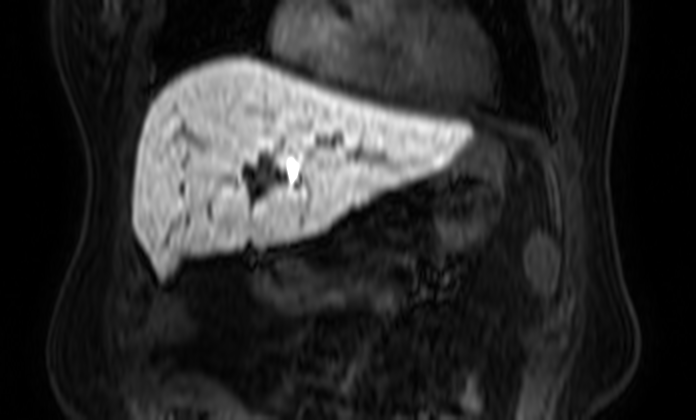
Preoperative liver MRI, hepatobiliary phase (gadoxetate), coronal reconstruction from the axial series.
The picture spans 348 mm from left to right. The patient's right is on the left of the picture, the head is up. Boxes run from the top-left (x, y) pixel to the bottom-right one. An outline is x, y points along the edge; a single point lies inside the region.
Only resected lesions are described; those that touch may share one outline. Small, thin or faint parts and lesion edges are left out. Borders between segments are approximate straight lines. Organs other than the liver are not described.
Findings:
- Segment II: (288, 88) to (471, 159)
- Segment III: outline 288,160 445,162 426,175 379,187 318,235 255,247 246,239 252,208 266,194 269,184 280,184 288,178 288,173 282,170
- Segment IV: outline 225,56 256,60 312,84 311,122 282,167 266,151 241,165 251,205 241,250 183,259 161,275 152,256 186,244 192,217 172,177 138,159 146,121 171,84
- Segment V: outline 137,160 154,164 171,177 181,189 181,202 191,217 191,238 164,255 147,255 132,226